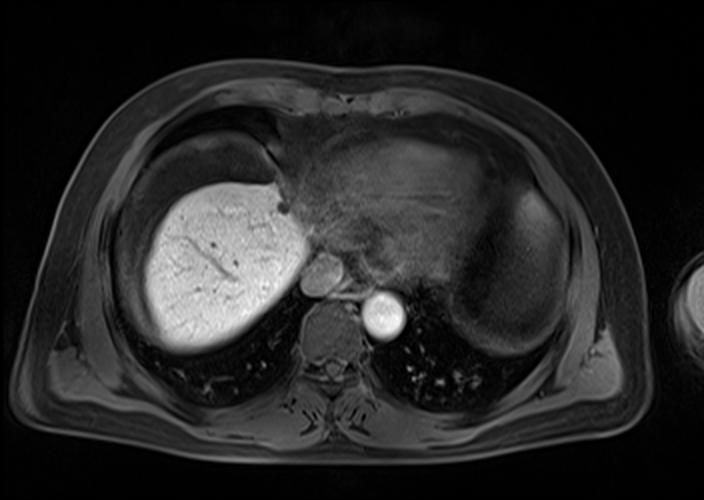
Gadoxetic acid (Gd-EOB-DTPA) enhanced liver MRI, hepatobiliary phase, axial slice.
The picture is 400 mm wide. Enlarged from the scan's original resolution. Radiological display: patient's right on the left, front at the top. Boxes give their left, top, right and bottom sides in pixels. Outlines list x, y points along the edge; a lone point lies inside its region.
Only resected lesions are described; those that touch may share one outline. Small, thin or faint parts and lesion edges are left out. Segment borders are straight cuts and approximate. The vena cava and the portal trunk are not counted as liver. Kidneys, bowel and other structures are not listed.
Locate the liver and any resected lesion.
The liver lies at left=146, top=184, right=301, bottom=351.